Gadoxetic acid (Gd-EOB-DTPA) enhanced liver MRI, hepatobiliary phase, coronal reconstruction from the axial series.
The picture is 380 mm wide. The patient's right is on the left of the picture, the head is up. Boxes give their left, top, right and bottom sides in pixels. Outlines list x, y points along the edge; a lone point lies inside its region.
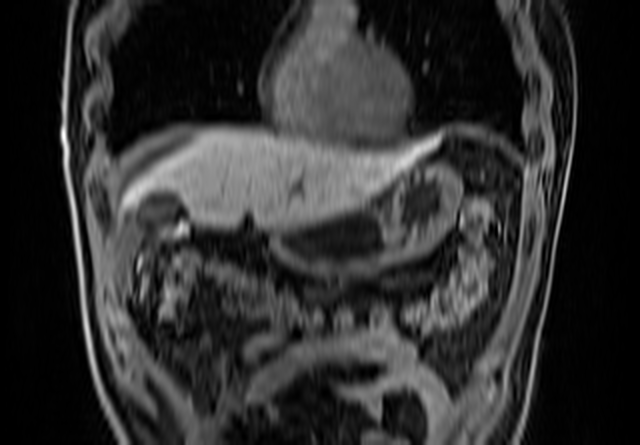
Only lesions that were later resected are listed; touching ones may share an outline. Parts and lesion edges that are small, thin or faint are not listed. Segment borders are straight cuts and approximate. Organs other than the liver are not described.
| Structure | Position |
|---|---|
| segment II (left lateral section, superior) | outline (294, 137) (299, 137) (301, 142) (323, 142) (325, 147) (351, 147) (353, 152) (402, 152) (404, 147) (412, 147) (414, 142) (426, 142) (428, 137) (435, 137) (435, 145) (393, 176) (380, 191) (274, 191) (292, 160) |
| segment III (left lateral section, inferior) | outline (269, 192) (372, 192) (373, 195) (366, 201) (359, 201) (356, 206) (349, 206) (347, 211) (337, 211) (335, 216) (323, 216) (321, 221) (303, 221) (300, 227) (257, 227) (254, 213) |
| segment IV (left medial section) | outline (213, 126) (293, 137) (287, 170) (254, 212) (247, 211) (236, 227) (203, 227) (200, 221) (192, 221) (176, 191) (147, 191) (136, 201) (128, 200) (130, 188) (139, 177) (165, 157) (188, 147) (199, 131) (211, 131) |
This slice passes through no resected lesion.